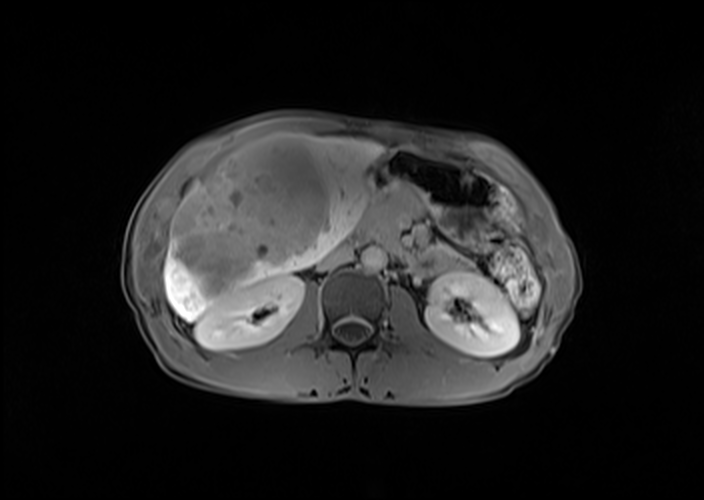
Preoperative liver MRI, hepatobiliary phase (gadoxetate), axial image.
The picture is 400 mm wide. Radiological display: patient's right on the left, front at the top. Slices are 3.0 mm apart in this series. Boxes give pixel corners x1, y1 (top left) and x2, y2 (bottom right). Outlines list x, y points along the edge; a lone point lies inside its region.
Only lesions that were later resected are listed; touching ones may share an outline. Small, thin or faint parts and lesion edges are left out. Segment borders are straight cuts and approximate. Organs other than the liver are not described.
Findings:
- Segment 4: outline 276,134 369,140 385,150 363,174 363,213 349,235 331,253 260,139
- Segment 5: outline 258,138 329,250 329,255 317,265 196,185 208,168
- Segment 6: outline 194,184 315,265 264,277 224,297 197,321 184,321 176,315 164,293 164,260 170,222
- Lesion: outline 262,136 301,142 327,188 331,219 307,251 279,263 262,261 241,280 239,289 206,295 200,280 172,253 178,210 194,184 203,182 218,164; located in segments 4, 5 and 6; 103 mm across on this slice; hypointense to the surrounding liver